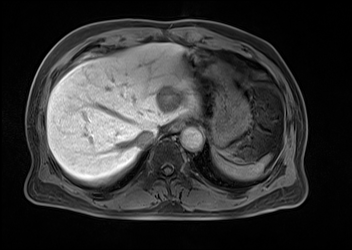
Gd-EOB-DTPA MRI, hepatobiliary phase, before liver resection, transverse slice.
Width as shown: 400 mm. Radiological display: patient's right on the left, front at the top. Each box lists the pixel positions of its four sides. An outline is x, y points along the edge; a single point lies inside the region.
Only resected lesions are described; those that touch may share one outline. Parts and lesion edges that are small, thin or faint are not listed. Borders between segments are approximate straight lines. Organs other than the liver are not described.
Segment I (caudate lobe) occupies left=144, top=123, right=157, bottom=136. Segment II (left lateral section, superior) lies at outline (150, 43) (177, 43) (184, 47) (183, 66) (194, 85) (195, 91) (196, 104) (192, 111) (182, 113) (161, 125) (158, 125) (154, 122) (145, 122) (112, 57) (132, 48). Segment IV (left medial section): outline (108, 57) (112, 58) (145, 123) (144, 125) (132, 121) (59, 84) (60, 79) (76, 66) (91, 59). Segment VII (right posterior section, superior) lies at outline (113, 145) (119, 146) (125, 150) (133, 146) (137, 146) (140, 148) (140, 151) (135, 160) (123, 170) (100, 182) (84, 182) (69, 175) (61, 168) (54, 156). Segment VIII (right anterior section, superior) lies at outline (56, 84) (132, 122) (143, 126) (143, 129) (131, 142) (54, 155) (51, 152) (47, 140) (46, 109) (49, 96). Focal liver lesion: left=156, top=85, right=184, bottom=112, lying in segment II, longest diameter 34 mm here, hypointense to the surrounding liver.